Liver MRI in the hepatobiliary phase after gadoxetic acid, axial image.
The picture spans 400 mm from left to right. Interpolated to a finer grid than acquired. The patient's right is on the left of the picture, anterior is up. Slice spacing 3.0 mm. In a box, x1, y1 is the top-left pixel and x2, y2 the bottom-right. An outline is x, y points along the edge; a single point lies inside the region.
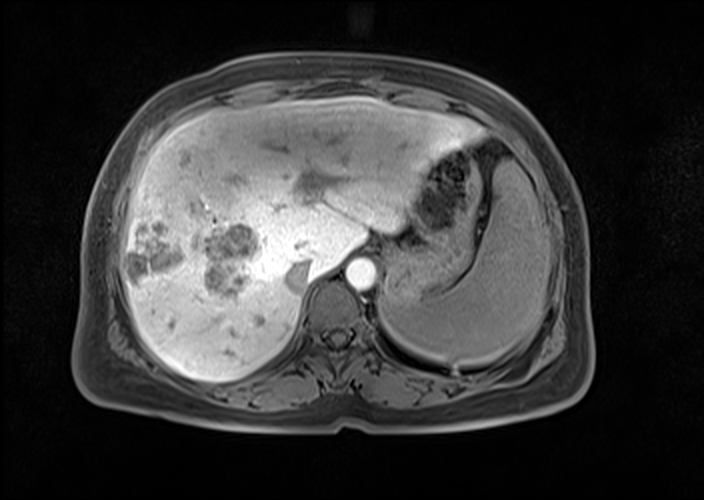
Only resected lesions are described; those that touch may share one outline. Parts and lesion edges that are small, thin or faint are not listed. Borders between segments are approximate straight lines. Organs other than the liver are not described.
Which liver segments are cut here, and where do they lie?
Segment 1 lies at outline 320,208 331,208 365,228 367,241 308,285 310,264 296,261 296,236 302,224. Segment 2: x1=322 y1=94 x2=483 y2=235. Segment 4: outline 280,98 321,98 323,110 327,207 320,207 301,224 295,243 182,127 182,122 210,106 243,106. Segment 7 occupies x1=128 y1=276 x2=301 y2=381. Segment 8: outline 178,124 291,238 295,244 295,261 287,275 157,289 128,287 120,269 120,234 132,182 142,158. Lesion 1: x1=122 y1=220 x2=185 y2=283, located in segment 8, longest diameter 39 mm here. Lesion 2 lies at x1=192 y1=224 x2=255 y2=293, located in segment 8, measuring 43 mm on this slice, hypointense to the surrounding liver.